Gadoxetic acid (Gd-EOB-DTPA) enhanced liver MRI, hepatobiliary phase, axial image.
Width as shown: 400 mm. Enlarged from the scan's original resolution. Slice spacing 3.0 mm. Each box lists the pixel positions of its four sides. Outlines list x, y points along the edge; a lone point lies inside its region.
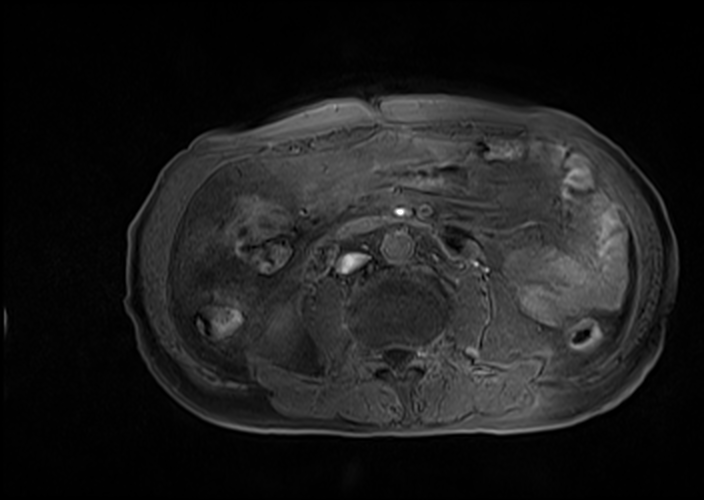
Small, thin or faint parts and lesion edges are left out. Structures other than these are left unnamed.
The right paraspinal muscle group lies at (363, 402). Left paraspinal muscle group: (440, 398).